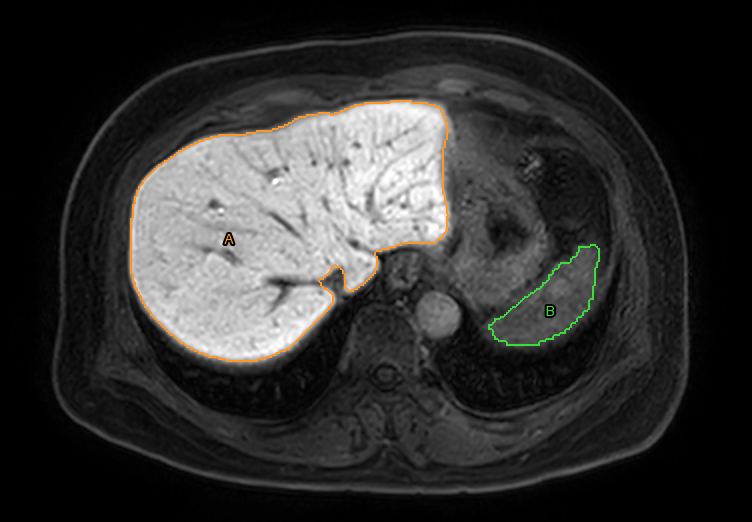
Liver MRI in the hepatobiliary phase after gadoxetic acid, transverse slice, with lettered outlines.
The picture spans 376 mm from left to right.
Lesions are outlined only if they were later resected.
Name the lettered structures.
A: liver
B: spleen